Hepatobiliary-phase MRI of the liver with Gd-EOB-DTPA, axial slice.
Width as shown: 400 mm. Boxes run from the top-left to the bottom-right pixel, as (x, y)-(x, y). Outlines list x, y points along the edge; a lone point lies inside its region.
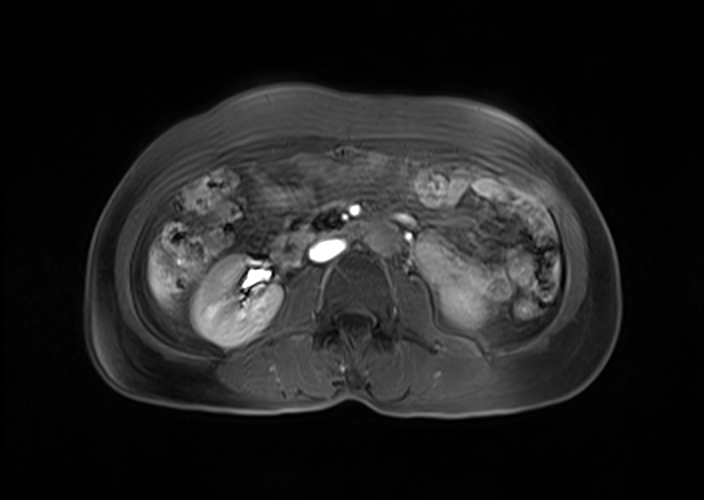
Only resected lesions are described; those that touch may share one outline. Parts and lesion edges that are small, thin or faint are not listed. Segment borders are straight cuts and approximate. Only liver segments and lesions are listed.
S6: (159, 282).
This slice passes through no resected lesion.